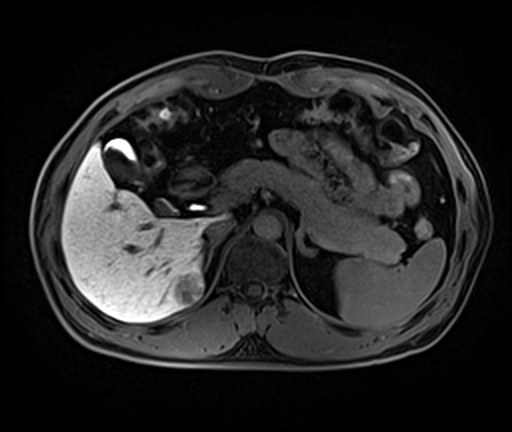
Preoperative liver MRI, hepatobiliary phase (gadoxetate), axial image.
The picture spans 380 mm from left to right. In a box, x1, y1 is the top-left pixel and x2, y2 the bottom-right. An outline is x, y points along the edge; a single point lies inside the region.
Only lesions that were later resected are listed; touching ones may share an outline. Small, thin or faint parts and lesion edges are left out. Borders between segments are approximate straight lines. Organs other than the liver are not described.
{"segment V": "outline 92,146 99,148 101,163 115,189 135,194 156,218 207,220 199,237 68,265 62,247 64,208 76,172", "segment VI": "outline 194,238 199,238 199,273 203,276 203,293 197,301 153,321 124,321 102,311 78,289 68,269 68,266 80,262", "hepatic lesion": "x1=174 y1=274 x2=203 y2=305; located in segment VI; longest diameter 28 mm here; hypointense to the surrounding liver"}